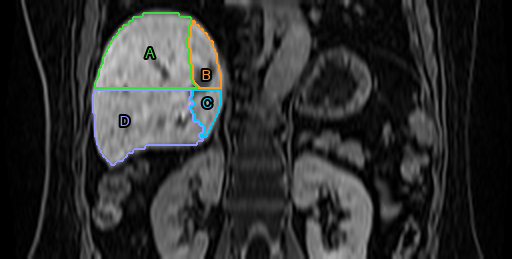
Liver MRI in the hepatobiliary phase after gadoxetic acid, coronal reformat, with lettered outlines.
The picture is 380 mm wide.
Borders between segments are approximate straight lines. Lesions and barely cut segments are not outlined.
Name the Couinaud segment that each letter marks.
A: Couinaud segment VIII
B: Couinaud segment VII
C: Couinaud segment VI
D: Couinaud segment V